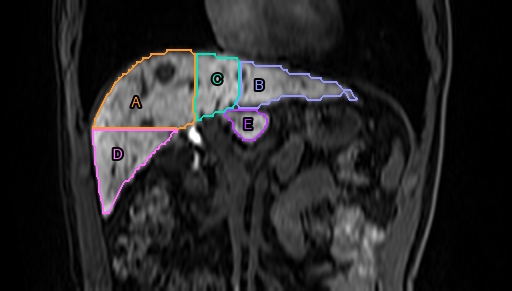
Liver MRI in the hepatobiliary phase after gadoxetic acid, coronal reformatted image, with regions outlined and lettered.
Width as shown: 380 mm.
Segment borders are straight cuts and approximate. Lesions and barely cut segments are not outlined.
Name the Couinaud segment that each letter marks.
A: segment 8
B: segment 2
C: segment 4
D: segment 5
E: segment 1